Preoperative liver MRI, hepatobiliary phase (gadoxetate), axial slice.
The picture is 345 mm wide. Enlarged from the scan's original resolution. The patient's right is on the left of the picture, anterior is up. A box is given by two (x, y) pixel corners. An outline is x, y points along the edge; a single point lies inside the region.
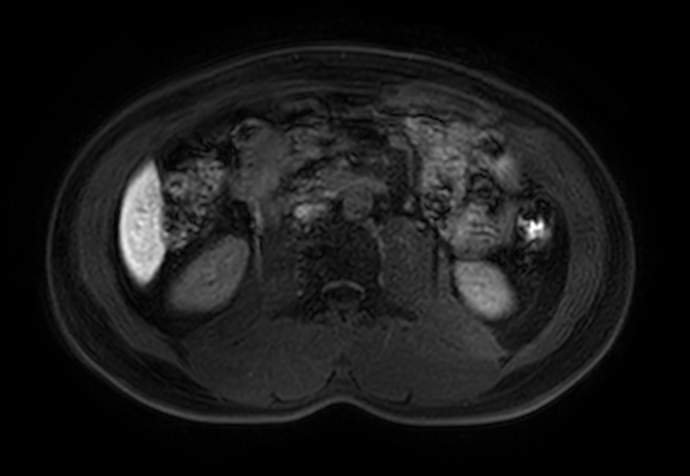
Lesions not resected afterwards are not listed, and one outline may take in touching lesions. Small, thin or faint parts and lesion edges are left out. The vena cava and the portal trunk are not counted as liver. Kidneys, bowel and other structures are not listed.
{"liver": "outline (148, 166) (155, 170) (159, 184) (157, 227) (163, 253) (151, 277) (144, 281) (136, 277) (126, 261) (120, 228) (126, 192)", "right back muscle group (paraspinal)": "outline (292, 318) (327, 334) (331, 340) (327, 377) (309, 393) (280, 397) (270, 391) (261, 399) (232, 397) (208, 387) (188, 365) (192, 354) (231, 346) (256, 330) (273, 330)", "left back muscle group (paraspinal)": "outline (392, 318) (405, 320) (412, 332) (425, 330) (460, 352) (495, 358) (499, 367) (493, 379) (467, 395) (451, 399) (422, 399) (414, 397) (411, 389) (395, 401) (368, 393) (354, 375) (352, 342) (360, 332)"}
This slice passes through no resected lesion.